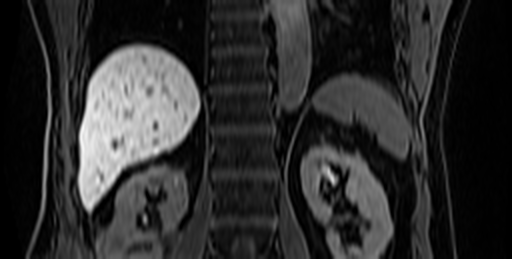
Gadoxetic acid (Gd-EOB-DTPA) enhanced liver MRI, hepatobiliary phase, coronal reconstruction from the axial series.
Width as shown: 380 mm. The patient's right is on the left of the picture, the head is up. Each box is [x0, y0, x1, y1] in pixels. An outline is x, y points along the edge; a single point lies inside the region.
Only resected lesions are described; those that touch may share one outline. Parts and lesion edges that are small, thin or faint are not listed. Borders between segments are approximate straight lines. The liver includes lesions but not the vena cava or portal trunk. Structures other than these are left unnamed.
The liver lies at [78, 45, 199, 209]. The spleen lies at outline 339,77 364,77 385,86 399,106 403,120 409,122 405,126 409,130 406,157 389,153 378,130 364,116 349,112 347,116 351,120 336,120 314,108 314,94 327,81 336,81.